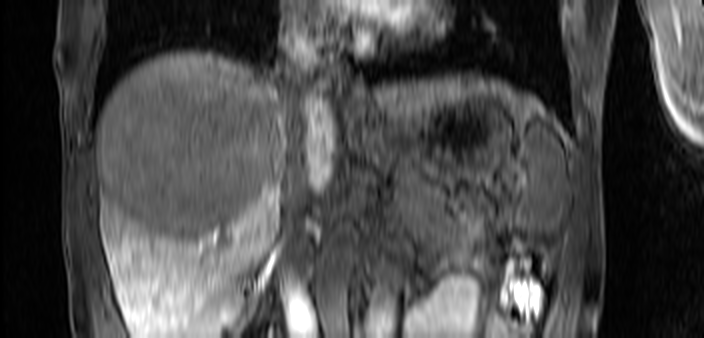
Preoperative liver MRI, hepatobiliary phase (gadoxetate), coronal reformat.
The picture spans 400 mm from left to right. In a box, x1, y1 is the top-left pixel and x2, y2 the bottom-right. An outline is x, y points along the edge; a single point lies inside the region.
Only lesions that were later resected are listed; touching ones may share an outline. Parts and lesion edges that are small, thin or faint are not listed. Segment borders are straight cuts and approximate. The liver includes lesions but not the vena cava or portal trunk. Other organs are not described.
Liver: outline 157,53 218,53 273,85 277,98 283,101 285,178 279,196 279,236 271,237 257,262 243,270 245,283 217,284 209,289 181,337 130,337 116,291 110,289 112,276 98,215 102,202 96,178 96,138 100,112 112,98 114,85 129,69 136,69 and outline 314,85 319,85 321,93 329,101 333,114 337,117 335,151 339,157 333,159 333,178 325,186 327,194 316,194 316,191 310,188 304,162 304,138 308,130 308,117 302,112 306,109 304,101 308,91 312,90 and point (413, 95). The spleen lies at outline 531,127 546,127 552,132 563,159 561,209 559,220 550,231 533,231 522,220 524,191 528,188 524,149 528,146. Hepatic lesion: outline 157,53 212,53 273,91 279,120 261,204 234,216 218,242 149,242 122,210 106,209 104,143 96,141 106,101 123,74, in segment VII, extending into segment VI, measuring 115 mm on this slice, hypointense to the surrounding liver.